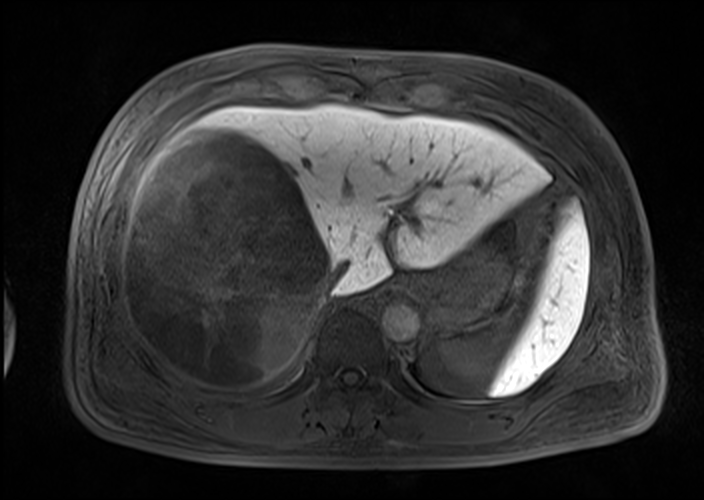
Preoperative liver MRI, hepatobiliary phase (gadoxetate), axial slice.
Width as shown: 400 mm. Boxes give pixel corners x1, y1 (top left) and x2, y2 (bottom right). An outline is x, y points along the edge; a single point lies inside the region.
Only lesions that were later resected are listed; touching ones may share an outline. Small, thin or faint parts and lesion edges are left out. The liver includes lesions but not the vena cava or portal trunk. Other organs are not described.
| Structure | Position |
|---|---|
| liver | box x1=122 y1=104 x2=553 y2=391 and outline 574,196 581,202 591,254 583,319 577,335 567,351 521,393 503,397 486,395 498,375 500,362 512,351 514,340 526,323 546,263 548,246 556,231 552,228 558,223 564,204 |
| spleen | x1=436 y1=334 x2=505 y2=387 |
| lesion | x1=122 y1=130 x2=333 y2=391; measuring 153 mm on this slice; hypointense relative to the liver |